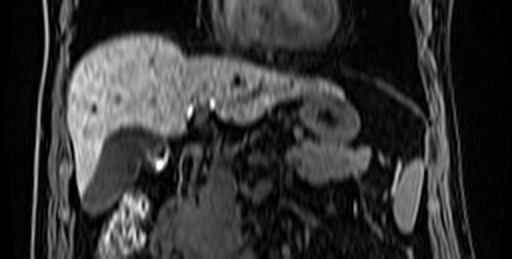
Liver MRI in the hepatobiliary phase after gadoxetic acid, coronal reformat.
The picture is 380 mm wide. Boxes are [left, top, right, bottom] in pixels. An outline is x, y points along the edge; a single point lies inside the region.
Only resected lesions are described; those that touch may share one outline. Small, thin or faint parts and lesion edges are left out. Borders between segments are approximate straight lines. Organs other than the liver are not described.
Segment II lies at outline 224,57 237,57 275,73 318,77 336,85 341,95 301,92 283,96 269,108 219,109 212,102 222,79. Segment III: outline 221,109 262,109 263,112 259,116 255,116 253,120 245,120 242,124 240,120 232,120 230,116 220,116. Segment IV: outline 131,32 156,32 164,40 170,40 183,57 223,57 221,79 211,104 195,104 185,118 183,132 174,137 163,137 150,128 128,124 126,120 124,98 130,75. Segment V: outline 68,121 127,122 127,124 123,124 121,128 115,128 112,133 107,134 101,146 99,160 93,171 93,176 89,179 83,193 80,193 76,180 74,142 72,140 72,134 70,132. Segment VIII is seen at outline 128,33 129,75 123,98 127,114 125,120 68,120 68,94 76,65 90,49 96,49 105,40 113,40 115,36 127,36.